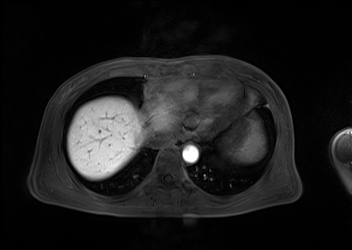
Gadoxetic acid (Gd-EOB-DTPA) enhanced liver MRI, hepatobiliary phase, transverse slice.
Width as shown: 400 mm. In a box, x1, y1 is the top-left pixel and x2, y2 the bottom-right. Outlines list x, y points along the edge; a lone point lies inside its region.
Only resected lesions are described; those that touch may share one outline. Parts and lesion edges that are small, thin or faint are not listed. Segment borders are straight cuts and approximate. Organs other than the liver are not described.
Couinaud segment IV: outline 104,98 116,98 128,103 137,116 141,128 89,102. Couinaud segment VII: outline 135,147 136,149 133,156 118,171 101,180 90,180 83,177 72,165 75,163. Couinaud segment VIII lies at outline 87,103 141,129 141,138 137,146 71,163 68,158 66,146 69,125 75,112.